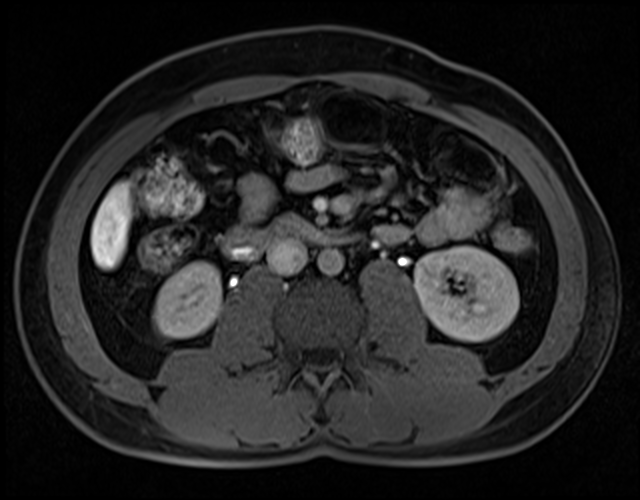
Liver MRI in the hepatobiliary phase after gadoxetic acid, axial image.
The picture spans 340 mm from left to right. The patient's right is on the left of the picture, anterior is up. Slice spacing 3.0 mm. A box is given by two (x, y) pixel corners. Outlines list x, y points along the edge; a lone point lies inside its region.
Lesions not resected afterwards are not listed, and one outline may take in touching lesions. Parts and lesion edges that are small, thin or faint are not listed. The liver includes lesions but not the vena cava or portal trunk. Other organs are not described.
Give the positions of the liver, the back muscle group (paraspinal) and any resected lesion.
The liver is seen at outline (116, 184) (125, 184) (127, 188) (129, 213) (123, 249) (113, 265) (100, 265) (92, 249) (94, 220) (106, 194). The right back muscle group (paraspinal) is seen at outline (240, 380) (269, 382) (272, 398) (303, 394) (311, 404) (305, 433) (289, 443) (208, 441) (182, 435) (162, 419) (160, 398) (164, 392) (182, 386) (215, 386). The left back muscle group (paraspinal) lies at outline (374, 372) (392, 376) (457, 372) (469, 376) (487, 390) (489, 413) (467, 429) (425, 441) (414, 439) (418, 431) (414, 427) (401, 439) (354, 443) (332, 429) (330, 404) (338, 392) (367, 390) (368, 378).
This slice passes through no resected lesion.